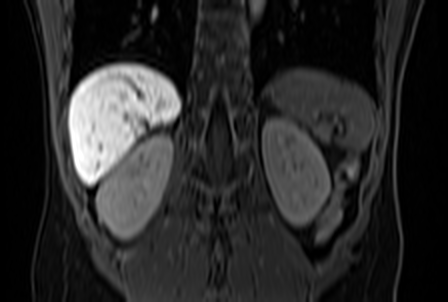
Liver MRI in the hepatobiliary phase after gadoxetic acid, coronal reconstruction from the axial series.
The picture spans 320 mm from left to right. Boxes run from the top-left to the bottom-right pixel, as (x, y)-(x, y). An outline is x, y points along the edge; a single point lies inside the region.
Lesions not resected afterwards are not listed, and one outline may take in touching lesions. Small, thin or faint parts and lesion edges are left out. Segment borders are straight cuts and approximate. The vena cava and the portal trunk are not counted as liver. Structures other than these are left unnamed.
Liver: outline (115, 63) (136, 63) (139, 67) (156, 71) (159, 76) (165, 76) (179, 97) (179, 112) (166, 125) (149, 129) (147, 133) (137, 137) (131, 143) (130, 150) (116, 163) (112, 163) (92, 184) (87, 184) (76, 170) (72, 153) (68, 124) (70, 101) (86, 76) (92, 76) (101, 67) (112, 67). The spleen is seen at outline (289, 71) (326, 71) (341, 84) (360, 88) (371, 101) (369, 141) (352, 150) (342, 145) (340, 139) (352, 127) (340, 108) (315, 108) (312, 121) (284, 116) (274, 89) (277, 84) (290, 86) (290, 80) (282, 78). The focal liver lesion lies at outline (137, 113) (140, 113) (142, 117) (148, 117) (149, 118) (149, 128) (148, 129) (139, 129) (138, 128) (140, 124) (140, 122) (139, 121) (135, 121) (134, 120) (134, 118) (136, 116) (136, 114), located in segment VI, 14 mm across on this slice, hypointense to the surrounding liver.